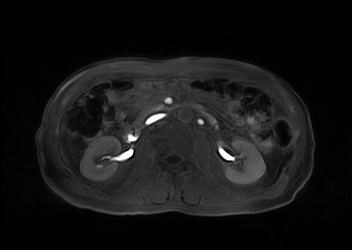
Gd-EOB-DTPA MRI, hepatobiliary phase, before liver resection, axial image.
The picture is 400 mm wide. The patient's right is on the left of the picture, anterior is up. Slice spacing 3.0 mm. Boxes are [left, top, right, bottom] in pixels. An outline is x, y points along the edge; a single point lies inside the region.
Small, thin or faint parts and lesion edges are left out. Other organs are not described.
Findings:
- Right back muscle group (paraspinal): (159, 191)
- Left back muscle group (paraspinal): (211, 195)